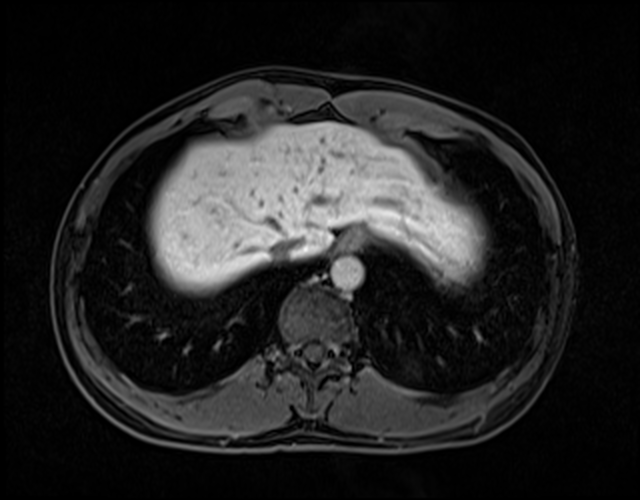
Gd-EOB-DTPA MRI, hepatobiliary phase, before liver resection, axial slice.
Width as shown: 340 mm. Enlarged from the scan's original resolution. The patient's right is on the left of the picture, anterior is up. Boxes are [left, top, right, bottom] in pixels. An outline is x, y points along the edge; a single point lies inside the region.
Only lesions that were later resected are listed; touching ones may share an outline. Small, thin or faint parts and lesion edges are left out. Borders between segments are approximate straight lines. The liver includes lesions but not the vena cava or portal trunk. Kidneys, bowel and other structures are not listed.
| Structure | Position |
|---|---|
| liver | outline 318,122 359,128 407,154 439,197 467,212 481,230 475,265 444,267 421,247 352,221 334,227 331,243 315,255 292,255 300,242 288,233 265,259 219,285 178,285 158,259 152,212 162,184 188,148 251,140 282,124 |